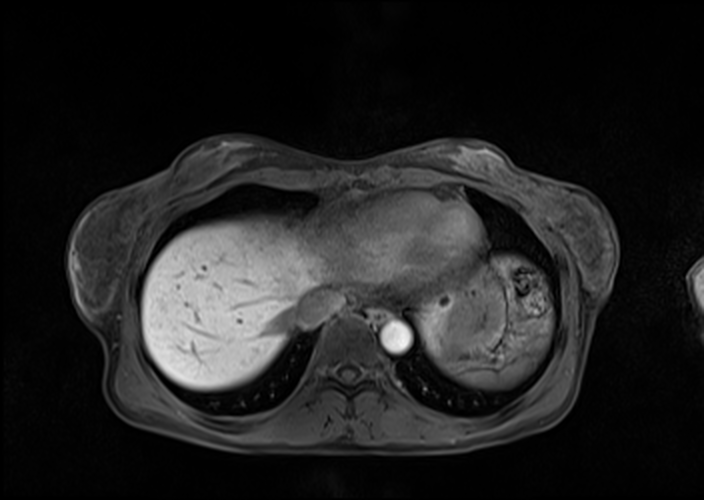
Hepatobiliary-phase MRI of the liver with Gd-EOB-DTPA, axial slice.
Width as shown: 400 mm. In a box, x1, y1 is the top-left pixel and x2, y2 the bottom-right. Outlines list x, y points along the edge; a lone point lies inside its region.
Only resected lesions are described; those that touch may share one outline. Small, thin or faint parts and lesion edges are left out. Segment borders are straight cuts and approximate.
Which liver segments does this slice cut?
Segments 2, 4, 7 and 8.
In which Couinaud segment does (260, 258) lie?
Segment 4.
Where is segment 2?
(436, 313).